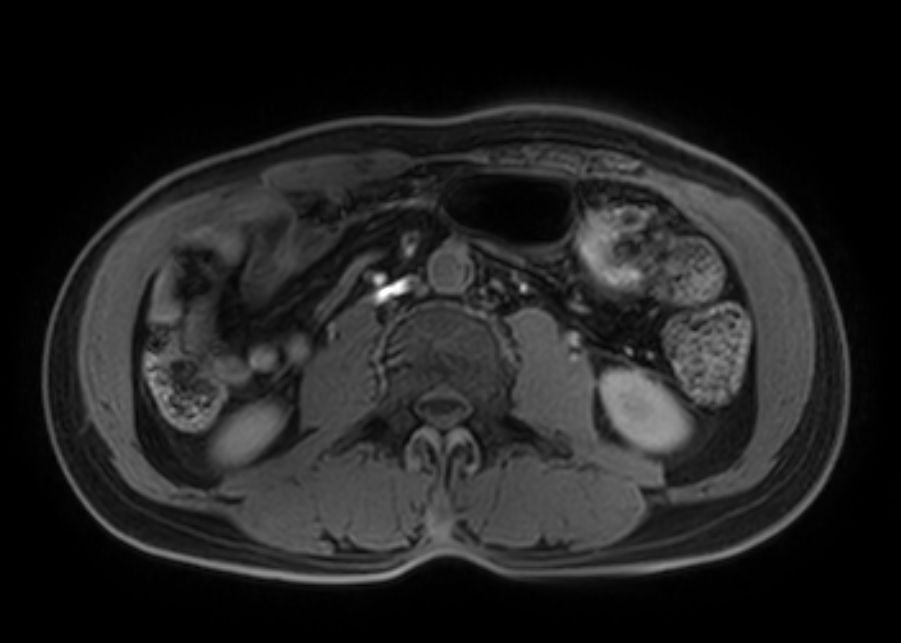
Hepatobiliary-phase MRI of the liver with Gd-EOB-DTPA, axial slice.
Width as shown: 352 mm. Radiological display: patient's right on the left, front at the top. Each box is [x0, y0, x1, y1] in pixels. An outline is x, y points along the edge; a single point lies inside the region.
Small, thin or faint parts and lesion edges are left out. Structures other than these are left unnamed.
The right paraspinal musculature lies at [242, 456, 433, 554]. The left paraspinal musculature occupies [458, 458, 642, 549].